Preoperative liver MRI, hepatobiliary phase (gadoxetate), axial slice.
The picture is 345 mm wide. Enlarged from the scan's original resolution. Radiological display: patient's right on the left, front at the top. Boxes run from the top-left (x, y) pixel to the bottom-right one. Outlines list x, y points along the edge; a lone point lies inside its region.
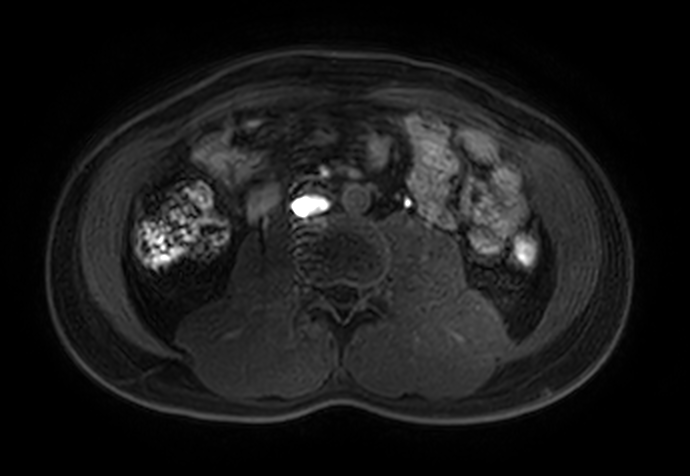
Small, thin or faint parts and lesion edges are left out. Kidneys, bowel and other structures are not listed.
The right back muscle group (paraspinal) occupies outline 278,312 291,316 292,330 315,332 327,346 331,365 313,389 287,397 262,393 245,399 226,399 202,383 196,371 196,360 202,354 231,342. The left back muscle group (paraspinal) lies at outline 402,312 413,312 424,324 447,334 474,356 491,360 493,371 489,379 467,395 439,399 407,391 399,397 386,397 362,385 348,369 358,328 397,320.